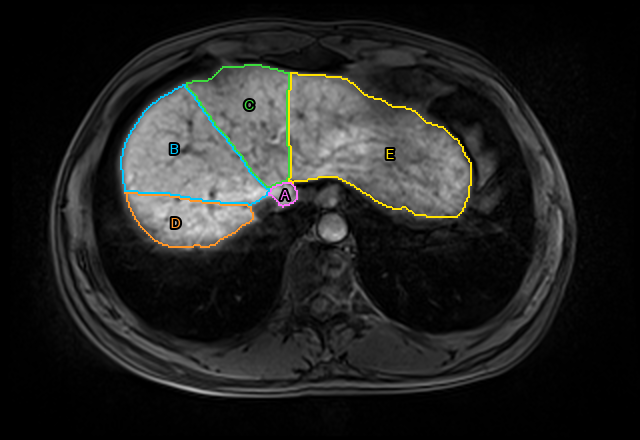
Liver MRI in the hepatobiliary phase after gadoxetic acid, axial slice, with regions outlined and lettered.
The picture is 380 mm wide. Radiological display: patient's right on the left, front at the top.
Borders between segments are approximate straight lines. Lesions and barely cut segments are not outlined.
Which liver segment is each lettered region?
A: segment I
B: segment VIII
C: segment IV
D: segment VII
E: segment II